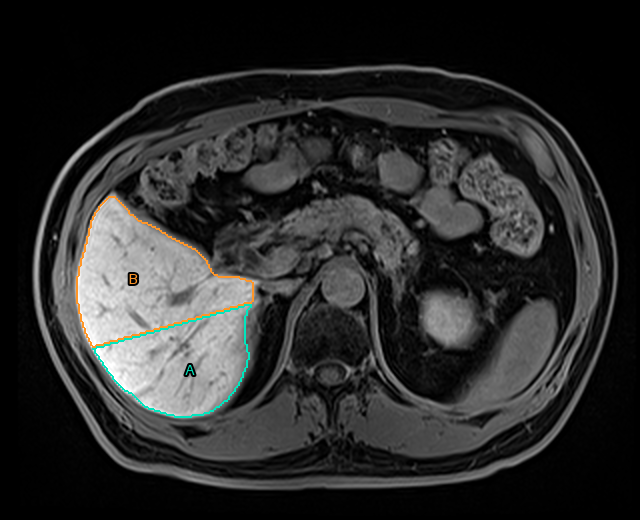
Liver MRI in the hepatobiliary phase after gadoxetic acid, axial image, with lettered outlines.
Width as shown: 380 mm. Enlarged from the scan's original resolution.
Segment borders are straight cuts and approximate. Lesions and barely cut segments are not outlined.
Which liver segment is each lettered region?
A: S6
B: S5